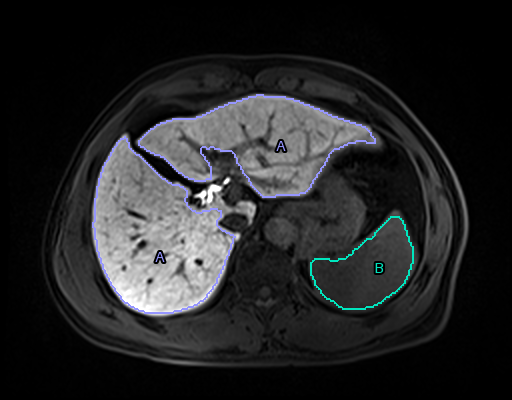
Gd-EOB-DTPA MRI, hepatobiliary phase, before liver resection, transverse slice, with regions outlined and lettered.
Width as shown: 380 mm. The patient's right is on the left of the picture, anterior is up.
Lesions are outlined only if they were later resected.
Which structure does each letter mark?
A: liver
B: spleen